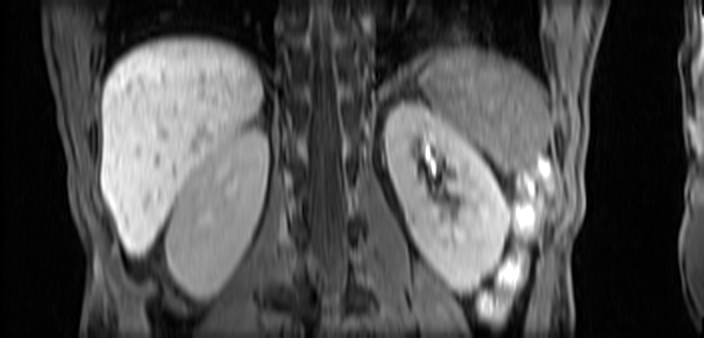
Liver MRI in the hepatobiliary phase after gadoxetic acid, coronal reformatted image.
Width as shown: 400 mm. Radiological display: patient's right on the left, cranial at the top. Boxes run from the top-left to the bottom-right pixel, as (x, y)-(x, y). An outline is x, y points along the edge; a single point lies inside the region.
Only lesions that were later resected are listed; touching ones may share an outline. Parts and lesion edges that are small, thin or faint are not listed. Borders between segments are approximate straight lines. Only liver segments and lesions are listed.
Segment VI lies at outline (104, 143) (221, 143) (220, 147) (213, 147) (207, 157) (197, 159) (185, 183) (179, 186) (167, 220) (142, 258) (131, 258) (126, 252) (114, 212) (102, 194) (100, 175). Segment VII lies at outline (167, 37) (204, 37) (207, 42) (220, 42) (257, 75) (261, 98) (255, 120) (239, 126) (230, 142) (104, 142) (102, 101) (110, 75) (123, 58) (138, 53) (145, 42) (164, 42).
No lesion that was later resected is cut by this slice.